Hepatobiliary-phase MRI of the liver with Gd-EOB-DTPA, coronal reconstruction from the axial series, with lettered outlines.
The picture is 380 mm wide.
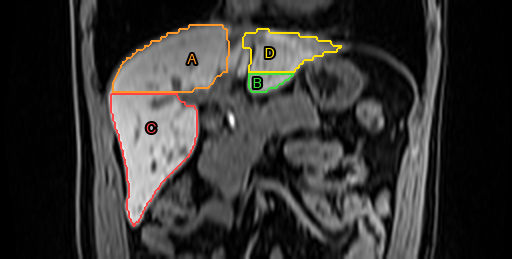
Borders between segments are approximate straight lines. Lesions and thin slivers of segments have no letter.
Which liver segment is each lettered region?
A: Couinaud segment VIII
B: Couinaud segment III
C: Couinaud segment V
D: Couinaud segment II